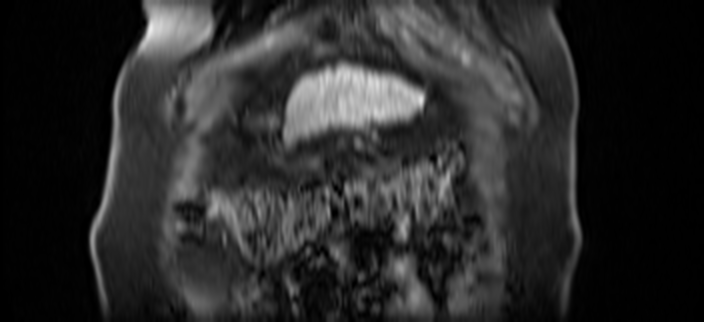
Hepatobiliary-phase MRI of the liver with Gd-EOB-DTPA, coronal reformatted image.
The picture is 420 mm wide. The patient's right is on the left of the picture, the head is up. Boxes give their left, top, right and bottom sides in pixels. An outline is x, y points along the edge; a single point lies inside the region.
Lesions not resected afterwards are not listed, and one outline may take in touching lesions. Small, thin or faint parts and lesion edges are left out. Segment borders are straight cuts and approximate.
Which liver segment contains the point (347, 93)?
Segment 2.
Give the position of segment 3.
Outline (286, 121) (385, 121) (385, 124) (371, 125) (368, 130) (329, 130) (326, 135) (307, 135) (294, 145) (285, 145) (280, 132).
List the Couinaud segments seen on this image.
Segments 2 and 3.
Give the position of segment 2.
Outline (339, 60) (342, 65) (360, 65) (362, 70) (380, 70) (382, 75) (402, 75) (411, 86) (419, 86) (423, 91) (423, 109) (410, 120) (286, 120) (286, 101) (302, 76) (309, 75) (311, 70) (333, 70).